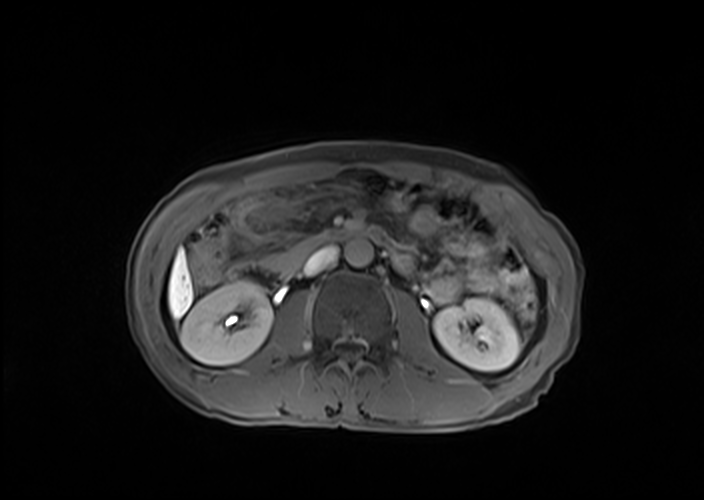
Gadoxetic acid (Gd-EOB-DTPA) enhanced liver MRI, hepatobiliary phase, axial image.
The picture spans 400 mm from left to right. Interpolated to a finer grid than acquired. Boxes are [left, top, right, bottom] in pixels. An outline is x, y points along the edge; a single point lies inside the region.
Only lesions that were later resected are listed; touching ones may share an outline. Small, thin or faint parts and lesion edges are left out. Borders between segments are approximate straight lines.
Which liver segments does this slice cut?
S6.
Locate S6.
[170, 270, 193, 317].